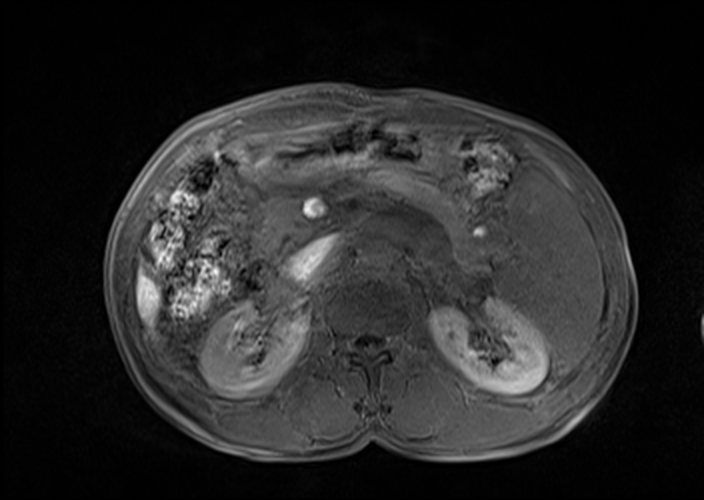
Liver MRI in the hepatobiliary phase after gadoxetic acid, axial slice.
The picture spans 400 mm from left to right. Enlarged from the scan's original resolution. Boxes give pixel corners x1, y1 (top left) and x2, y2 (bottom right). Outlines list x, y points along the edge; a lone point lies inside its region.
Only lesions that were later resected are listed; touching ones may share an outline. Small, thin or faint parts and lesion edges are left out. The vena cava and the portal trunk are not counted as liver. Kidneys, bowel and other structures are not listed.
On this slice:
- Liver: x1=136 y1=272 x2=159 y2=329
- Spleen: x1=500 y1=170 x2=601 y2=369
- Right paraspinal musculature: x1=220 y1=370 x2=361 y2=447
- Left paraspinal musculature: x1=378 y1=370 x2=527 y2=445